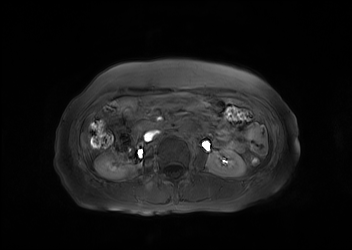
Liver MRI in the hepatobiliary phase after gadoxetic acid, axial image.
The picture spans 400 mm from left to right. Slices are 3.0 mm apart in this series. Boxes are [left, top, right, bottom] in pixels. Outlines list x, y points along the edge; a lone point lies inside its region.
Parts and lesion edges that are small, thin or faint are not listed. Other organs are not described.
{"right paraspinal musculature": "(151, 192)", "left paraspinal musculature": "(214, 190)"}